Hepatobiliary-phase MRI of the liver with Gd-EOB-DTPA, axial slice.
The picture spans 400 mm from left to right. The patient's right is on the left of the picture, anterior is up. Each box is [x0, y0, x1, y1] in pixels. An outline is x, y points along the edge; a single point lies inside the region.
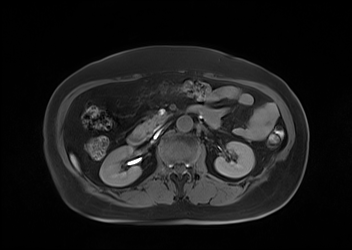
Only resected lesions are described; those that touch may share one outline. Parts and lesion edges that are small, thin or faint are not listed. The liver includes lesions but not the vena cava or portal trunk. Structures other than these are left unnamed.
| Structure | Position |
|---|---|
| right paraspinal musculature | outline 152,180 162,181 165,184 171,181 174,186 173,201 169,203 153,203 144,207 137,207 126,203 122,198 120,198 120,194 138,189 |
| left paraspinal musculature | outline 203,178 228,188 239,187 241,191 225,205 211,205 208,203 192,204 184,192 184,186 186,183 194,183 |
This slice passes through no resected lesion.